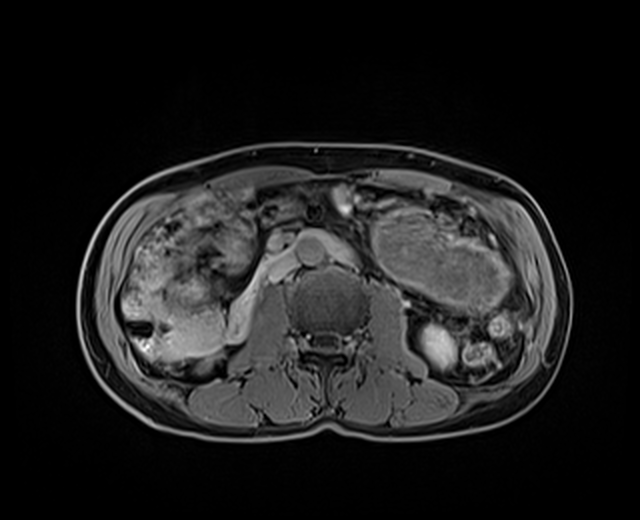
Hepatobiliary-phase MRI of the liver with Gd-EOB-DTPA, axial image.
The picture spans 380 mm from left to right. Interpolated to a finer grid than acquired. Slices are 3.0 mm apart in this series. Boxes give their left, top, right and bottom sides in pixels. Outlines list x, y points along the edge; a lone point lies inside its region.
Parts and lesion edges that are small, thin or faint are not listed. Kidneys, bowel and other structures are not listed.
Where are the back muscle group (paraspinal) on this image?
The right back muscle group (paraspinal) is seen at left=190, top=368, right=321, bottom=425. The left back muscle group (paraspinal) lies at left=334, top=370, right=457, bottom=427.